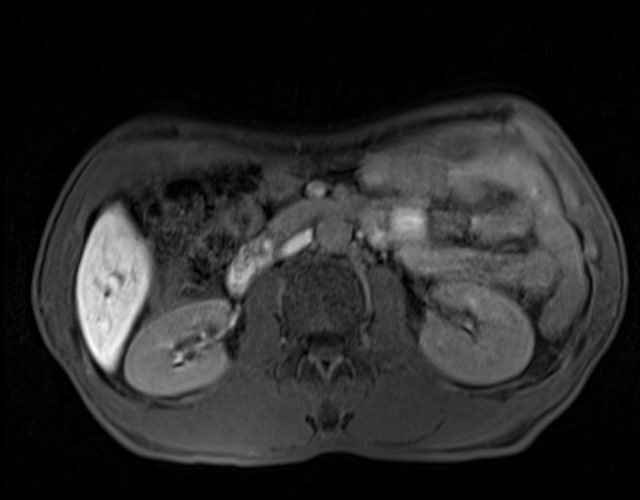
Hepatobiliary-phase MRI of the liver with Gd-EOB-DTPA, axial slice.
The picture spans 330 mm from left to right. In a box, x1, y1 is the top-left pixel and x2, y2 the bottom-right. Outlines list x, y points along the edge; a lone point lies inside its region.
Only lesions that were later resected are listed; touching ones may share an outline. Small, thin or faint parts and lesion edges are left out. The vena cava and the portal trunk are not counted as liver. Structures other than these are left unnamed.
Liver: x1=74 y1=204 x2=151 y2=375. The right paraspinal muscle group is seen at x1=142 y1=372 x2=319 y2=447. The left paraspinal muscle group lies at (395, 405).